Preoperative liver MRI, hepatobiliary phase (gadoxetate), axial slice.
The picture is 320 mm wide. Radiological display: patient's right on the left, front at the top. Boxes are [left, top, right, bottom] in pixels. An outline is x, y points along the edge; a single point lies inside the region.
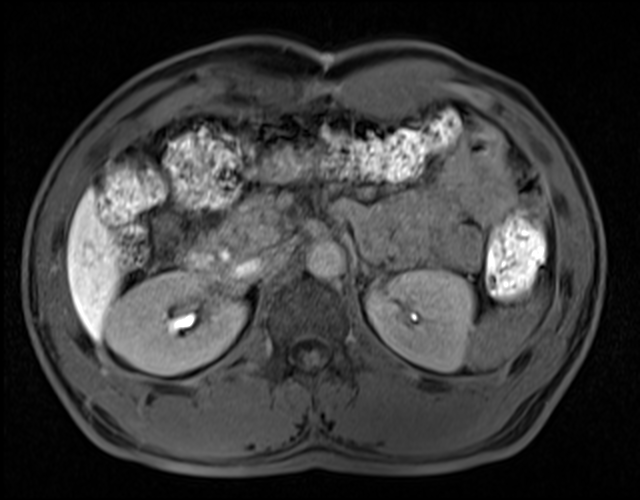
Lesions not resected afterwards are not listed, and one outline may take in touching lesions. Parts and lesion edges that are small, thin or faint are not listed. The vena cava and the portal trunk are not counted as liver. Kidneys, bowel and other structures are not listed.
The liver lies at outline 88,192 93,194 95,213 111,242 115,266 115,285 101,316 99,335 92,335 84,325 68,279 70,230 76,210. The spleen is seen at outline 540,292 547,294 547,303 517,349 493,367 474,367 470,361 470,342 478,320 494,312 519,312. The right paraspinal muscle group lies at outline 252,378 263,380 270,392 293,382 303,394 303,415 295,431 277,445 258,451 250,443 231,455 198,455 166,447 148,429 146,414 162,398 188,390 197,394 216,382. The left paraspinal muscle group lies at outline 372,370 393,372 414,392 479,388 493,410 493,427 465,443 403,449 388,449 383,439 334,433 334,420 320,405 324,386 335,382 357,390 360,374.
No resected lesion lies on this slice.